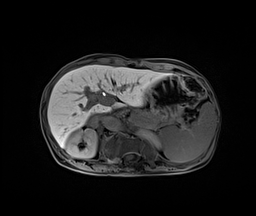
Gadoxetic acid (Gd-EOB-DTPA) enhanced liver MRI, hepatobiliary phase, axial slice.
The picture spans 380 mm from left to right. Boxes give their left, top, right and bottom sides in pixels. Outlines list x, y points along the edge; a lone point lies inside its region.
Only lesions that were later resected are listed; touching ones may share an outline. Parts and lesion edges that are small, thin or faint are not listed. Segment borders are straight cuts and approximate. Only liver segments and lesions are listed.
{"segment I (caudate lobe)": "outline (116, 102) (123, 103) (123, 105) (118, 107) (113, 106) (109, 111) (104, 111) (103, 112) (96, 111) (98, 105) (112, 107)", "segment III (left lateral section, inferior)": "outline (116, 67) (150, 70) (154, 72) (164, 73) (166, 75) (158, 79) (148, 87) (143, 93) (142, 103) (140, 105) (135, 106) (122, 101) (118, 96) (115, 94)", "segment IV (left medial section)": "outline (89, 65) (104, 65) (114, 67) (114, 80) (111, 81) (114, 86) (114, 94) (107, 92) (98, 86) (87, 66)", "segment V (right anterior section, inferior)": "outline (85, 66) (87, 67) (98, 87) (98, 89) (93, 91) (88, 87) (84, 89) (83, 93) (87, 100) (84, 108) (54, 90) (53, 88) (65, 74)", "segment VI (right posterior section, inferior)": "outline (53, 90) (90, 112) (83, 124) (68, 134) (64, 141) (63, 146) (61, 146) (54, 137) (48, 121) (48, 107)"}
No lesion that was later resected is cut by this slice.